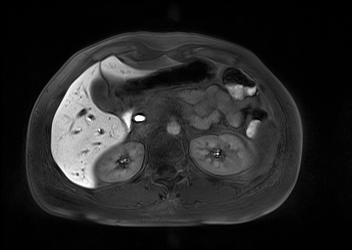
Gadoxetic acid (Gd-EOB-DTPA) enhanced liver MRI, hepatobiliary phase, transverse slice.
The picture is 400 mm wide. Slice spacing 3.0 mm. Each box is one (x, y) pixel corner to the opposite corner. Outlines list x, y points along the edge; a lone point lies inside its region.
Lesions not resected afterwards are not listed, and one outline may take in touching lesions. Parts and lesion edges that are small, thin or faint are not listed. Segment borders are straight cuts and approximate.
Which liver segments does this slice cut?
Couinaud segments III, IV, V and VI.
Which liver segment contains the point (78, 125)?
Couinaud segment V.
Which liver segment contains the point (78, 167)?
Couinaud segment VI.
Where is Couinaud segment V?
Outline 76,79 89,88 90,99 100,111 114,115 121,120 125,133 122,140 118,142 63,156 53,157 51,152 52,121 66,91.